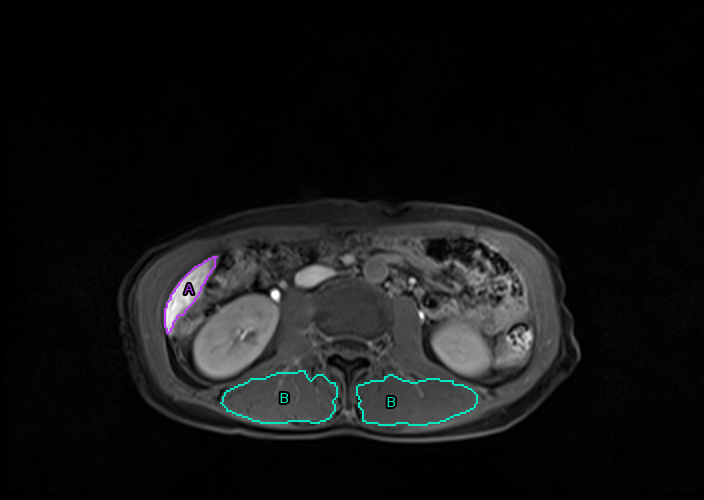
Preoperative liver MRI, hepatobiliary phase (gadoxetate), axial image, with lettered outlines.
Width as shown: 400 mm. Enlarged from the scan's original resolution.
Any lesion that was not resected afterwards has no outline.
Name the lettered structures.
A: liver
B: paraspinal muscle group